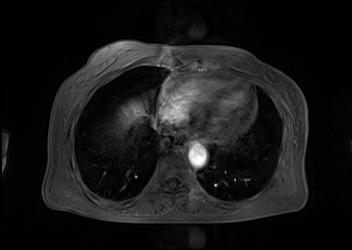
Gd-EOB-DTPA MRI, hepatobiliary phase, before liver resection, axial image.
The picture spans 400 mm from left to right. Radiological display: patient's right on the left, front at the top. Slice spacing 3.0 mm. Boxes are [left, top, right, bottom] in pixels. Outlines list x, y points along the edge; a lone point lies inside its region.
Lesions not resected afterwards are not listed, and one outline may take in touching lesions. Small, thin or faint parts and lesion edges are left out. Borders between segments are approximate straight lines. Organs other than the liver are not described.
{"segment 8": "[119, 103, 142, 127]"}
No lesion that was later resected is cut by this slice.